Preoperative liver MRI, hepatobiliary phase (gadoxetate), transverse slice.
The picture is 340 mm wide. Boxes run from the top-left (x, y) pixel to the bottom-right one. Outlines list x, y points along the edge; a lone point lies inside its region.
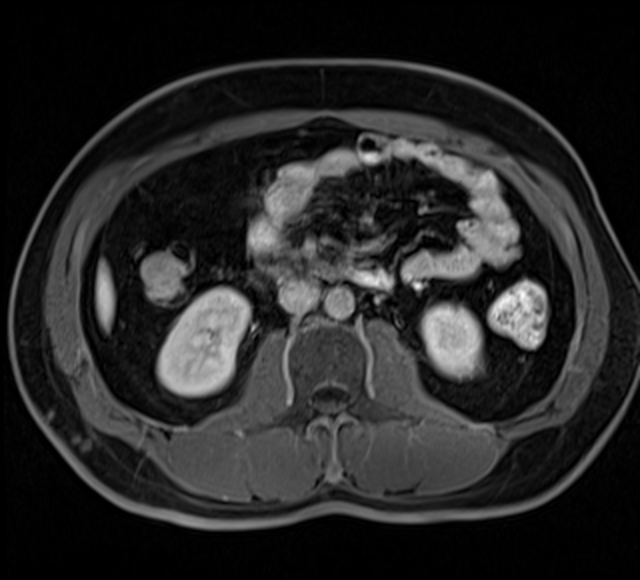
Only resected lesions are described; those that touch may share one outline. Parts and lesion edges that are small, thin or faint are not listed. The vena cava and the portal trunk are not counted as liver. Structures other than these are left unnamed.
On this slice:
- Liver: outline 102,268 107,272 109,285 111,286 111,315 107,321 102,319 102,316 100,315 100,306 98,305 98,274
- Right paraspinal muscle group: outline 274,428 291,430 302,444 311,444 318,432 325,436 321,473 313,485 289,499 260,499 255,493 251,499 234,499 188,487 172,475 166,461 166,448 178,436 225,434 237,438
- Left paraspinal muscle group: outline 390,418 409,420 412,426 421,422 452,430 483,428 493,440 495,455 481,477 447,491 418,493 385,485 381,489 366,489 344,463 344,434 348,428 379,426
No lesion that was later resected is cut by this slice.